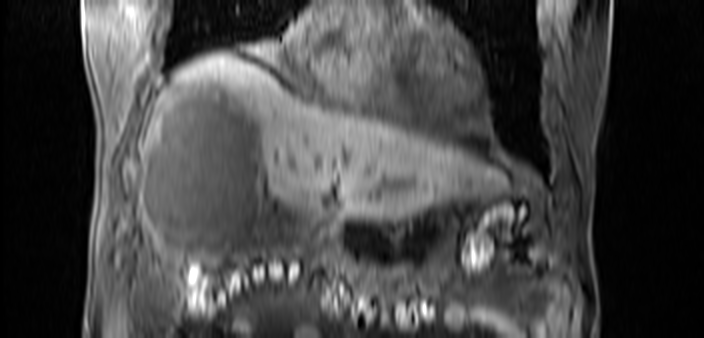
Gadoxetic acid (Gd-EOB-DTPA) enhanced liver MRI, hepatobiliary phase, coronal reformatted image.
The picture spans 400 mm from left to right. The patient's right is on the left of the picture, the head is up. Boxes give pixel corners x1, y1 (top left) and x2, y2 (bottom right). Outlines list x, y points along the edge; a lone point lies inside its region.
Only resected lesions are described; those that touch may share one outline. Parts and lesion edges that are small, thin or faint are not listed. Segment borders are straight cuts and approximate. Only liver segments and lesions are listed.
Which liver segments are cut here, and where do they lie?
Segment II: (379, 152). Segment III: (358, 198). Segment IV: (311, 152). Segment V is seen at (190, 216). Segment VIII: (213, 121). The lesion lies at x1=140 y1=85 x2=271 y2=247, lying in segments V and VIII, measuring 98 mm on this slice, hypointense relative to the liver.